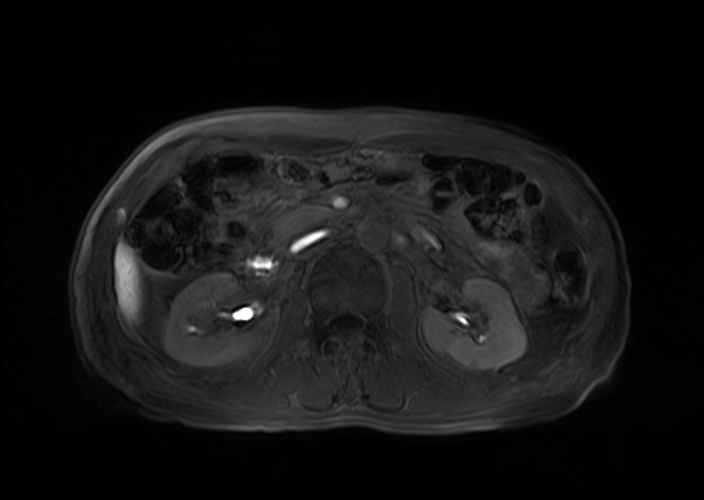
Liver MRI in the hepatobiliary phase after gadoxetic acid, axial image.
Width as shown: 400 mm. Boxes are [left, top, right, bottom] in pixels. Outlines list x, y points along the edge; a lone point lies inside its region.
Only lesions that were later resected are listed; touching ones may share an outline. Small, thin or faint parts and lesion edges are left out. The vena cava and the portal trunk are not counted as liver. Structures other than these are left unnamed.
The liver occupies outline 118,242 123,242 129,246 137,268 139,305 135,317 130,317 125,311 122,311 118,301 118,290 116,289 116,246. The right back muscle group (paraspinal) lies at (313, 386). The left back muscle group (paraspinal) lies at (404, 379).
No lesion that was later resected is cut by this slice.